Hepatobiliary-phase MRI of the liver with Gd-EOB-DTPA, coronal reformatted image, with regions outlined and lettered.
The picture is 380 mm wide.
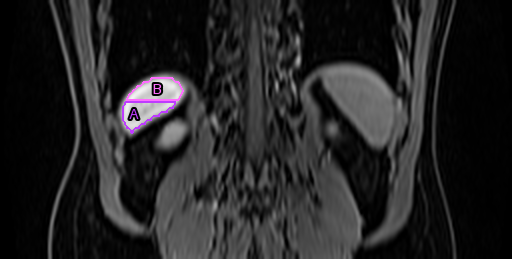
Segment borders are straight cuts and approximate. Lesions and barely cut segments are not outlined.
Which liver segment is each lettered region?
A: segment VI
B: segment VII